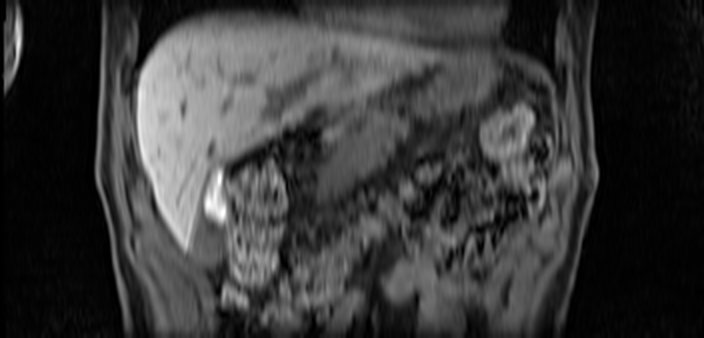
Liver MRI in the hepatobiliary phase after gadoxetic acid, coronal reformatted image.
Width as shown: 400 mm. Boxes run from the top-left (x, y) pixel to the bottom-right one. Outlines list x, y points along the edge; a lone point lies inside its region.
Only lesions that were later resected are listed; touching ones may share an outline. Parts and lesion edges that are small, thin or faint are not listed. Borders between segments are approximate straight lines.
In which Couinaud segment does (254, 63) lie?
Segment IV (left medial section).
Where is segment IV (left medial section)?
Outline 197,16 282,16 302,21 313,32 327,32 317,43 321,51 311,88 283,101 281,114 289,125 230,163 214,162 216,91 192,78 160,77 162,43 182,42 186,22.
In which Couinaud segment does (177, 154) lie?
Segment V (right anterior section, inferior).
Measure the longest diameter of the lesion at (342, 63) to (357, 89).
About 16 mm.
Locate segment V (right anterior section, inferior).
Outline 139,121 213,121 213,162 205,170 193,225 189,228 191,236 184,247 156,204 156,191 152,188 154,180 146,172 140,157.
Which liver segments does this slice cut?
Segments II, III, IV, V and VIII.